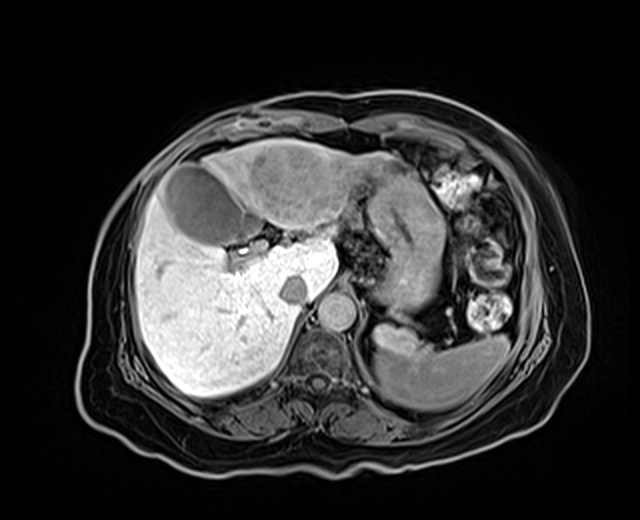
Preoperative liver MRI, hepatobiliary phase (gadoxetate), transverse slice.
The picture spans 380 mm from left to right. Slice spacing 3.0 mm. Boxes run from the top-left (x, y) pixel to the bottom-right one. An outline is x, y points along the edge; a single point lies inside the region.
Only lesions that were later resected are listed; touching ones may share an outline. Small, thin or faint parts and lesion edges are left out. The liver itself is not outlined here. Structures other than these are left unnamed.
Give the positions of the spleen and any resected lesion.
The spleen lies at (374, 338) to (507, 405). Focal liver lesion: (236, 144) to (389, 227), measuring 93 mm on this slice.